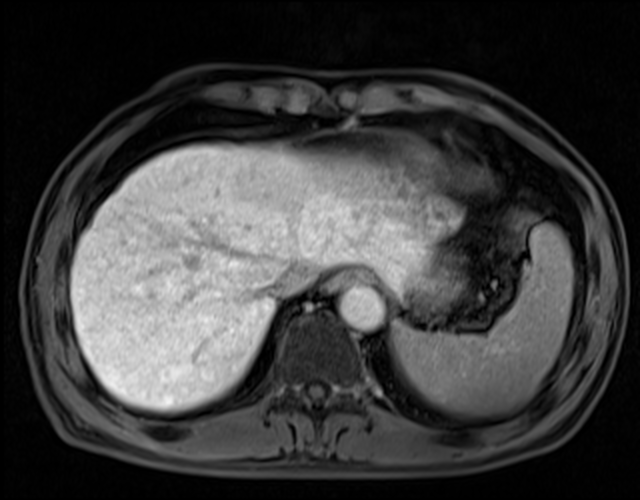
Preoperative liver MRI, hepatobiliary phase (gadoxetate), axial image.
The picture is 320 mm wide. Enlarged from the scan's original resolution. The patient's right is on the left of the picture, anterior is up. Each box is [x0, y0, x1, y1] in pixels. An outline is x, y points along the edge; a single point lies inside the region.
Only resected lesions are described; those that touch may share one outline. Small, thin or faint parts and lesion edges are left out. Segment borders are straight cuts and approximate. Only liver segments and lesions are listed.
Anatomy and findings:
- S2: (331, 206)
- S4: (220, 187)
- S7: (160, 352)
- S8: (125, 249)
- Lesion: outline 306,150 347,150 393,160 400,168 435,180 461,213 443,237 427,245 406,245 400,239 405,223 390,223 368,215 367,211 356,217 350,211 349,201 320,191 316,174 298,161; in S2; 86 mm across on this slice; darker than the surrounding parenchyma